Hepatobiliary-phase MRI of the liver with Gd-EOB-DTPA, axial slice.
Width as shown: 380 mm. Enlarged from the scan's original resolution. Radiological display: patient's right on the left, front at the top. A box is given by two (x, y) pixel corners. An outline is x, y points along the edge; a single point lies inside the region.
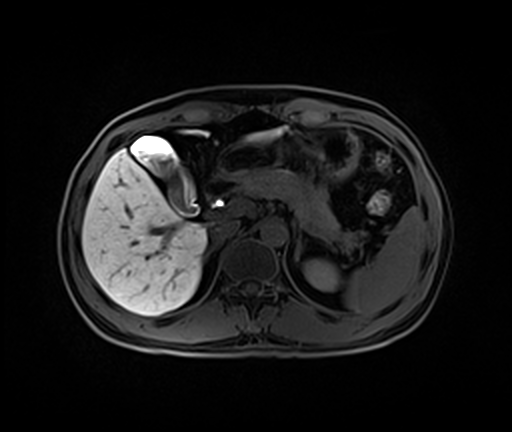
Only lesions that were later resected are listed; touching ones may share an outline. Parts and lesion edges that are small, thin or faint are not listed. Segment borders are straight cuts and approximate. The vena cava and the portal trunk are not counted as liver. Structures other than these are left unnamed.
The liver is seen at outline (124, 146) (127, 146) (133, 161) (149, 174) (169, 207) (180, 218) (205, 228) (205, 243) (199, 252) (199, 281) (195, 291) (175, 309) (166, 309) (155, 315) (142, 315) (133, 309) (118, 305) (94, 279) (84, 263) (84, 226) (94, 188) (104, 168) (108, 167) (114, 154) and outline (176, 130) (209, 130) (211, 135) (209, 137) (202, 137) (201, 135) (184, 135) (183, 133) (176, 133) and outline (276, 126) (289, 126) (289, 131) (277, 141) (244, 141) (252, 132) (263, 132). The spleen is seen at outline (412, 208) (419, 214) (419, 259) (411, 283) (401, 295) (379, 309) (352, 309) (348, 303) (348, 286) (352, 276) (372, 265) (390, 236) (398, 229) (404, 214).